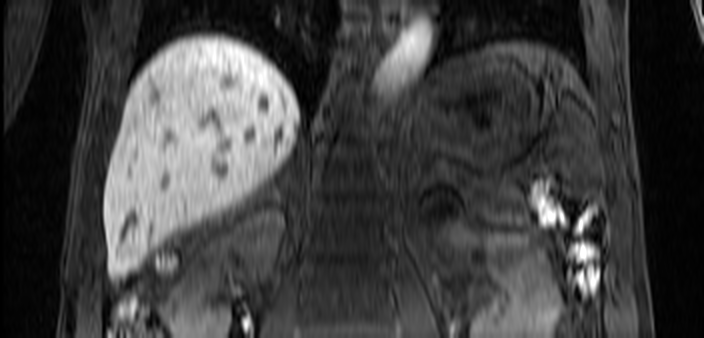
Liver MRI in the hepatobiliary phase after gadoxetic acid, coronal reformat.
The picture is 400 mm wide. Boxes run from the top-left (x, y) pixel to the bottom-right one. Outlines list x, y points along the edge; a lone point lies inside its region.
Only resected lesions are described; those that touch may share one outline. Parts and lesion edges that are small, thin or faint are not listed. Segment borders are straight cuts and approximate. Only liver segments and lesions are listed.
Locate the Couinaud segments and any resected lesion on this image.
Segment 5 is seen at outline 107,169 143,169 143,172 137,173 134,179 117,180 119,188 115,189 113,194 107,194 105,196 109,207 107,215 105,216 104,186 106,183. Segment 6 occupies outline 144,169 275,172 216,216 173,231 136,274 111,279 106,196 120,188 118,180 134,180. Segment 7 is seen at outline 189,32 236,37 275,64 297,101 299,117 280,168 148,168 156,162 156,154 148,149 156,148 162,138 152,135 156,122 146,104 152,96 132,80 155,53. Segment 8: outline 131,84 139,85 151,96 145,101 155,122 151,135 160,137 161,141 156,147 147,149 155,154 155,162 149,163 147,168 108,168 122,120 122,101.
No resected lesion lies on this slice.